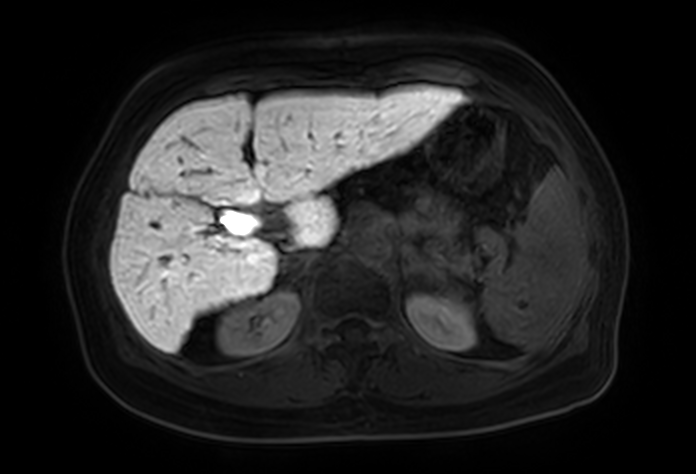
Gadoxetic acid (Gd-EOB-DTPA) enhanced liver MRI, hepatobiliary phase, axial image.
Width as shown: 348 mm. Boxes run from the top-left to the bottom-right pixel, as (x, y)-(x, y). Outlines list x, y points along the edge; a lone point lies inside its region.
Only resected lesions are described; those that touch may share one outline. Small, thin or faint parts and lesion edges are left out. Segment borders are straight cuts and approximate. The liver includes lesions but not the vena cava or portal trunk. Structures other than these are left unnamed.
The liver lies at outline (402, 84) (453, 88) (461, 99) (409, 147) (313, 194) (335, 212) (323, 245) (300, 245) (288, 204) (261, 193) (253, 205) (210, 205) (208, 236) (243, 234) (273, 248) (269, 285) (198, 311) (175, 351) (136, 329) (112, 283) (110, 248) (120, 198) (134, 191) (132, 164) (180, 106) (243, 94) (253, 112) (284, 90) (379, 96). The spleen is seen at outline (548, 174) (559, 174) (575, 200) (581, 265) (577, 266) (571, 297) (547, 335) (533, 343) (500, 341) (498, 332) (488, 325) (482, 302) (486, 301) (488, 286) (512, 265) (522, 249) (530, 202).
No resected lesion lies on this slice.